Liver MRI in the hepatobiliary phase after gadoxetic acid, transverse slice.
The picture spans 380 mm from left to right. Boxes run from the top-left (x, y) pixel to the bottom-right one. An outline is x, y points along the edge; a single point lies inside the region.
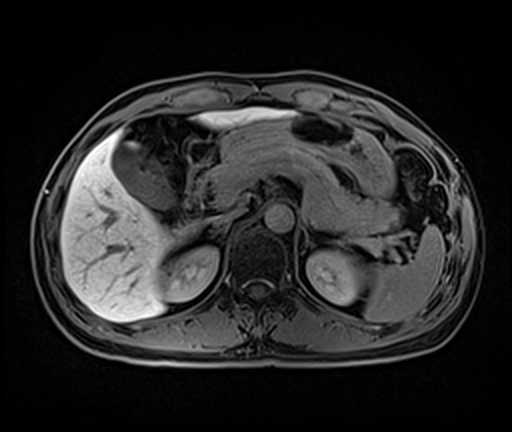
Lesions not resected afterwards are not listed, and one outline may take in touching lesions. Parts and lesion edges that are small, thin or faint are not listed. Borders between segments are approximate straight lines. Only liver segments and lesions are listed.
Segment III (left lateral section, inferior): outline 254,106 287,110 291,113 281,117 264,117 263,119 252,119 245,123 232,123 231,125 220,125 219,127 210,125 200,119 200,114 206,112 241,110 242,108 253,108. Segment V (right anterior section, inferior): outline 102,142 111,148 109,165 123,189 151,212 157,223 167,230 167,235 173,238 173,243 64,265 60,236 70,186 84,158. Segment VI (right posterior section, inferior) lies at outline 170,244 173,245 163,254 157,266 157,295 163,306 163,311 157,315 140,317 133,321 106,319 92,311 74,293 64,275 64,266 70,264.
No resected lesion lies on this slice.